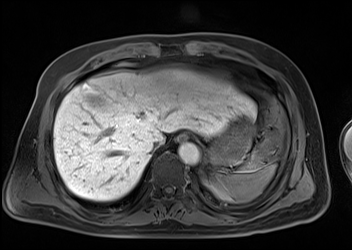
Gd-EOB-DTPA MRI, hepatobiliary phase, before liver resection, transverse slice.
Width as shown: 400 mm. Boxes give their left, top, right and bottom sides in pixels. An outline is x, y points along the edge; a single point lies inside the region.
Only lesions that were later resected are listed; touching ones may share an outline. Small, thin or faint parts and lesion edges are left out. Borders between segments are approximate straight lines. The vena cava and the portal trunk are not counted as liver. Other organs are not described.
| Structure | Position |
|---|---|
| liver | outline (172, 68) (186, 69) (193, 71) (195, 75) (210, 77) (247, 95) (256, 105) (256, 120) (245, 115) (237, 117) (213, 138) (190, 128) (161, 131) (163, 138) (160, 141) (164, 143) (152, 143) (148, 161) (137, 182) (119, 198) (99, 201) (70, 190) (60, 177) (52, 150) (55, 118) (64, 96) (77, 85) (93, 78) (122, 72) (148, 73) |
| spleen | outline (269, 166) (274, 167) (271, 177) (264, 184) (259, 193) (250, 199) (240, 200) (233, 197) (225, 189) (223, 184) (219, 181) (219, 175) (252, 174) (266, 169) |